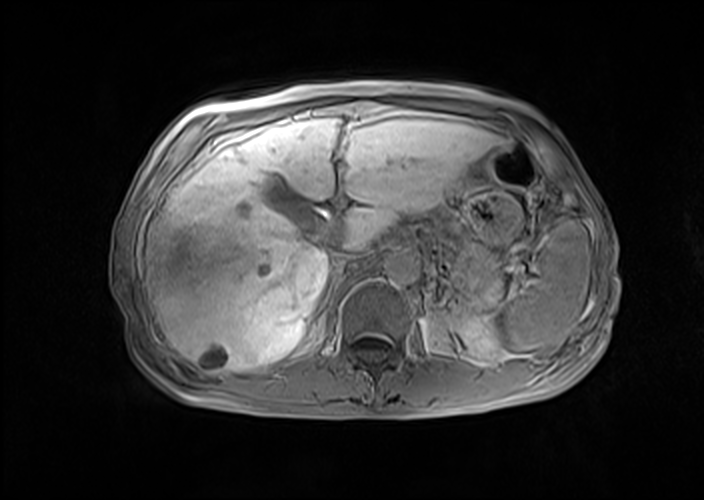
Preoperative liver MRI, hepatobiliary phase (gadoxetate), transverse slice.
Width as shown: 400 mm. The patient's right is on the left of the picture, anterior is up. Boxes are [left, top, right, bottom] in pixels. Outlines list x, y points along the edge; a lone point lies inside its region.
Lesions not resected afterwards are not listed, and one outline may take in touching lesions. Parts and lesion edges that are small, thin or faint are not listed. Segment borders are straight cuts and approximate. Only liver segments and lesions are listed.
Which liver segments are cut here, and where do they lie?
S1: (361, 225). S3 lies at (404, 164). S4 is seen at (300, 151). S5: (215, 231). S6 lies at (243, 326). The liver lesion occupies [150, 216, 247, 301], lying in S5, 57 mm across on this slice, hypointense to the surrounding liver.